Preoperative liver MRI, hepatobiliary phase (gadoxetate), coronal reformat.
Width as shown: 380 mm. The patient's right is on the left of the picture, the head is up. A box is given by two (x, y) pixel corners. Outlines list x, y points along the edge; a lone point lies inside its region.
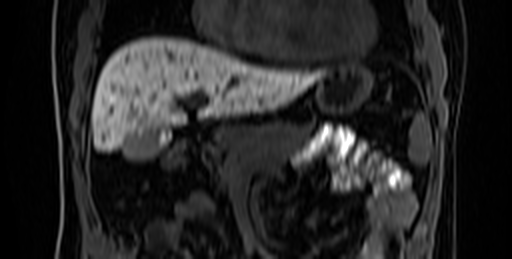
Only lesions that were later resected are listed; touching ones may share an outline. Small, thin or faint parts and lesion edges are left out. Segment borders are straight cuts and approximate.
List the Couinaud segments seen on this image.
Segments 2, 3, 4, 5 and 8.
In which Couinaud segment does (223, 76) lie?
Segment 2.